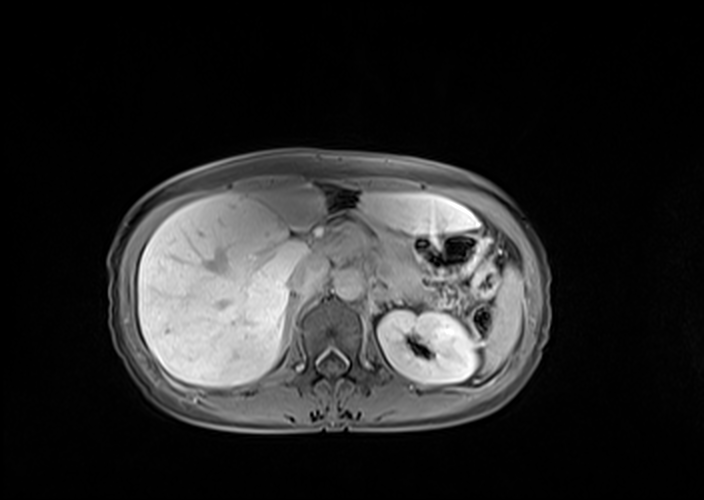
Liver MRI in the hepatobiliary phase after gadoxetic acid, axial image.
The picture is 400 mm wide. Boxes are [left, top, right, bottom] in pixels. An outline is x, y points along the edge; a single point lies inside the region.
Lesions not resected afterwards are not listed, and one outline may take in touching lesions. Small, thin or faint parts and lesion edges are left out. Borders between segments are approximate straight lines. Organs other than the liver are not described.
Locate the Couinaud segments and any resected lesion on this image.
S3 occupies outline 362,192 441,194 467,206 477,216 481,227 455,233 408,235 364,213 358,207. S5 lies at outline 222,194 235,194 259,202 287,226 288,240 307,246 307,251 297,260 287,278 287,307 140,261 152,234 170,214 200,198. S6 lies at outline 140,262 287,308 281,349 275,363 253,381 235,387 200,387 174,379 148,351 138,323.
No lesion that was later resected is cut by this slice.